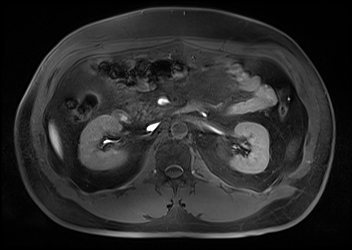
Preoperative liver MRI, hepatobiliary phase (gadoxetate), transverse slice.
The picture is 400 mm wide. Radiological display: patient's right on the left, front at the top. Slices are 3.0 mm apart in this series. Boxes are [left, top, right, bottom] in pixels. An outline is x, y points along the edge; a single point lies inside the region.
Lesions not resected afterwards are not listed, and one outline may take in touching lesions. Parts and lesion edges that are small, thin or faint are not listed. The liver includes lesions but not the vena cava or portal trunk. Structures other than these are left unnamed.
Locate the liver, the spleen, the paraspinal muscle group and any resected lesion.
The liver lies at [49, 121, 62, 158]. The spleen lies at [286, 140, 298, 157]. Right paraspinal muscle group: [92, 184, 172, 221]. The left paraspinal muscle group occupies [179, 182, 259, 221].
This slice passes through no resected lesion.